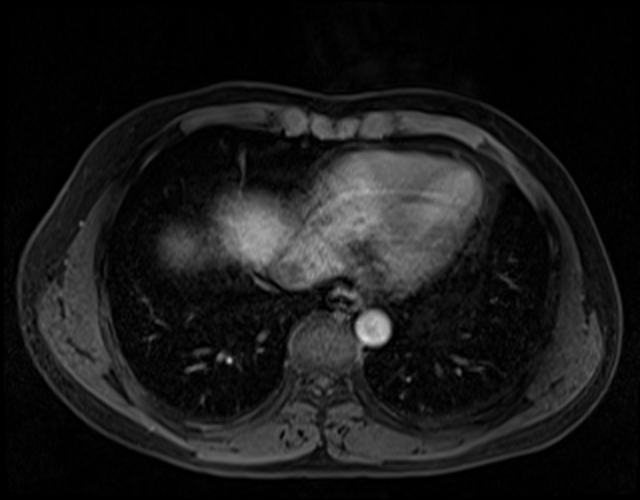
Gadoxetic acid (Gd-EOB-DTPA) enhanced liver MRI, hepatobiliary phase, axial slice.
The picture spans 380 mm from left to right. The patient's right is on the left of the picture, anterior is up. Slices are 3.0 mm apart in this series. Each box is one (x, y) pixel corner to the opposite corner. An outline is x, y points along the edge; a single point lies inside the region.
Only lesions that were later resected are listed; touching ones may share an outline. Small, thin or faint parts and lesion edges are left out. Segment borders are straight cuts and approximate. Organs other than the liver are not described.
{"segment IV (left medial section)": "outline 246,200 263,200 267,202 267,205 281,220 283,224 283,239 273,251 264,249 245,233 236,229 231,223 228,223 224,215 226,206 234,202 245,202", "segment VIII (right anterior section, superior)": "outline 226,222 267,250 269,255 261,261 244,259 223,249 214,249 191,259 178,259 172,255 170,242 174,238 185,236 207,244 214,241 218,230"}